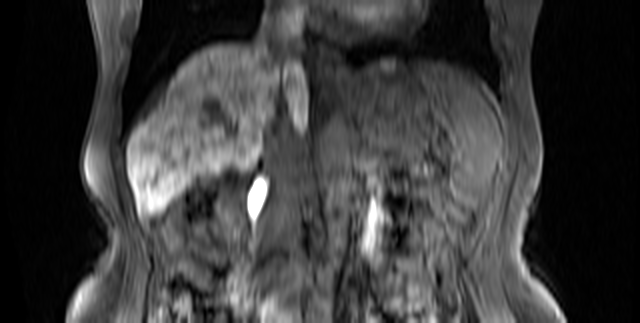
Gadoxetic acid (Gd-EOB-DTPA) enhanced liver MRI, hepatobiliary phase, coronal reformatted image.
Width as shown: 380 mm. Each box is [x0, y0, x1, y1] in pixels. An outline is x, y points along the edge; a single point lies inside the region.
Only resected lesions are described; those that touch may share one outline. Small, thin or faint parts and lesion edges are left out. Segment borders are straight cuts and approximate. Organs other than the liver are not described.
Segment I is seen at (290, 83). Segment V is seen at (165, 154). Segment VIII is seen at (232, 78).